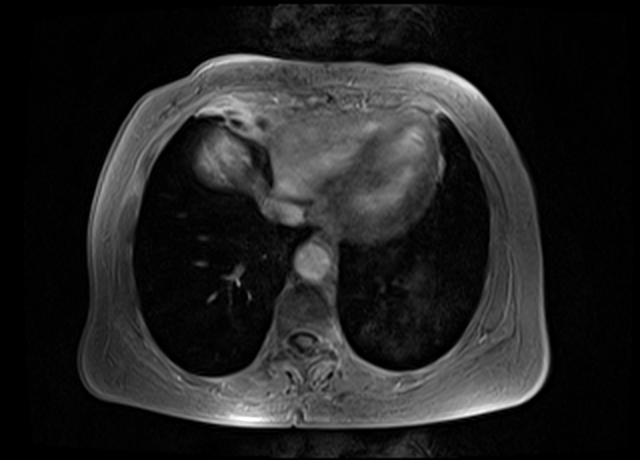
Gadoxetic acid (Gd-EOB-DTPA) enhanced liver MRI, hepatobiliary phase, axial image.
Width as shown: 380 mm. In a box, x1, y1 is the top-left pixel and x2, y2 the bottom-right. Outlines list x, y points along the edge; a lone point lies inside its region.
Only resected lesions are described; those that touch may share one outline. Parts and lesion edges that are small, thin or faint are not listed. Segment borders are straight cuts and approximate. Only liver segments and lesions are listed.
Segment IV lies at (222, 157).